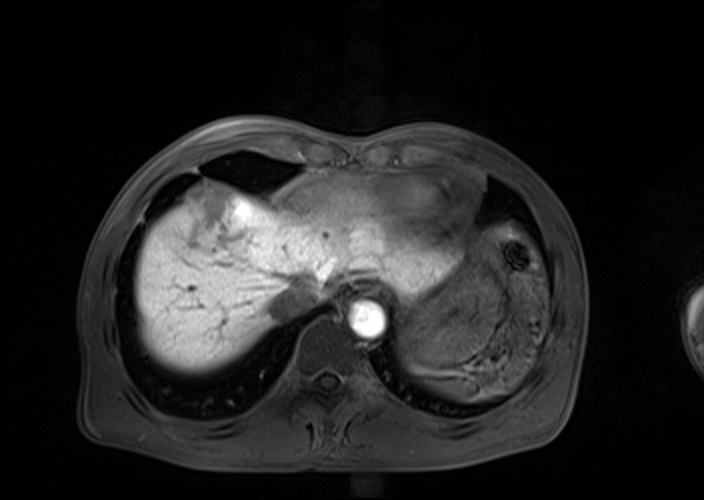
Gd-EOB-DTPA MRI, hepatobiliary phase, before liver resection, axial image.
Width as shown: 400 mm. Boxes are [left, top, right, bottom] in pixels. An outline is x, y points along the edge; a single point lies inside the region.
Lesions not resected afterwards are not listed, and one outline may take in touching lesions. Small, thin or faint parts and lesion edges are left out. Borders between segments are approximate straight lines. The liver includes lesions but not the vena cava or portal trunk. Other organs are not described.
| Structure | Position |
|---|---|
| liver | outline 202,186 225,186 268,212 288,214 313,214 336,196 361,194 375,204 396,232 451,252 455,263 437,283 413,297 400,295 377,275 345,283 326,283 313,275 290,277 285,289 265,306 271,323 245,349 213,367 178,367 160,359 144,339 136,293 138,264 152,228 |
| spleen | [442, 382, 475, 391] |
| liver lesion | [192, 186, 235, 229]; lying in segment IV, extending into segment VIII; measuring 26 mm on this slice; hypointense relative to the liver |